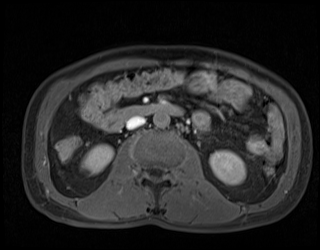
Gadoxetic acid (Gd-EOB-DTPA) enhanced liver MRI, hepatobiliary phase, axial image.
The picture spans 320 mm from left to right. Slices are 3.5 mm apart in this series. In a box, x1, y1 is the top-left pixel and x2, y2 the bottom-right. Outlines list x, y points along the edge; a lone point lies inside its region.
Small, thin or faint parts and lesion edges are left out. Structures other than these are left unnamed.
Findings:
- Right paraspinal musculature: x1=79 y1=188 x2=151 y2=218
- Left paraspinal musculature: x1=161 y1=188 x2=238 y2=222